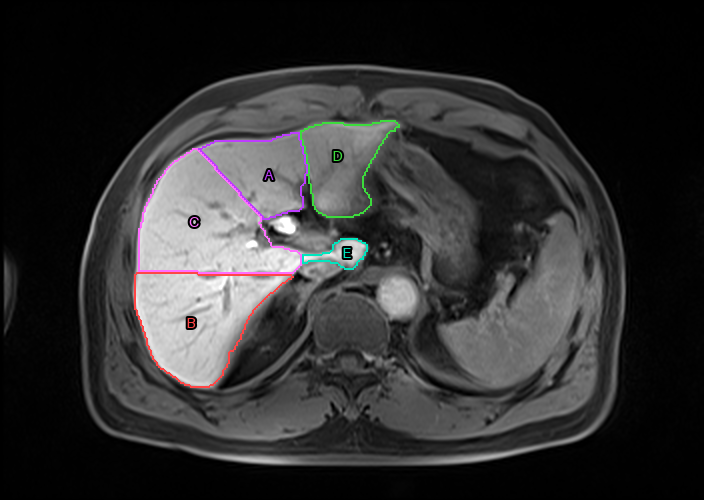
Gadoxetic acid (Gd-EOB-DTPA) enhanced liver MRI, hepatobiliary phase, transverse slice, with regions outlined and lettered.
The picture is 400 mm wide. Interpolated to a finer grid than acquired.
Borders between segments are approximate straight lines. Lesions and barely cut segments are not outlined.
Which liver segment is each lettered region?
A: segment IV
B: segment VII
C: segment VIII
D: segment III
E: segment I